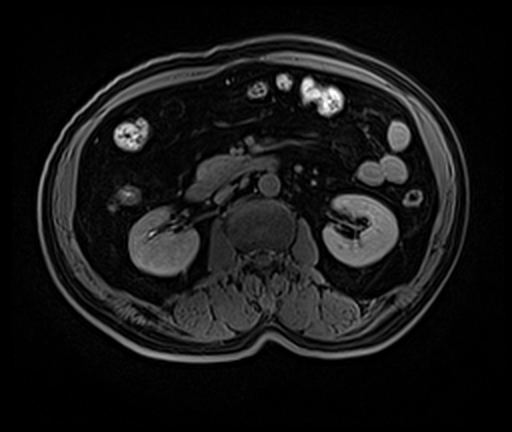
Hepatobiliary-phase MRI of the liver with Gd-EOB-DTPA, axial slice.
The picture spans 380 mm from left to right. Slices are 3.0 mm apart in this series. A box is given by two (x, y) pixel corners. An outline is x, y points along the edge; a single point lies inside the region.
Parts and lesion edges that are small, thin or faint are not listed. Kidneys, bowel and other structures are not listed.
Right paraspinal muscle group (erector spinae): (174, 276)-(259, 337). The left paraspinal muscle group (erector spinae) lies at (270, 274)-(359, 337).